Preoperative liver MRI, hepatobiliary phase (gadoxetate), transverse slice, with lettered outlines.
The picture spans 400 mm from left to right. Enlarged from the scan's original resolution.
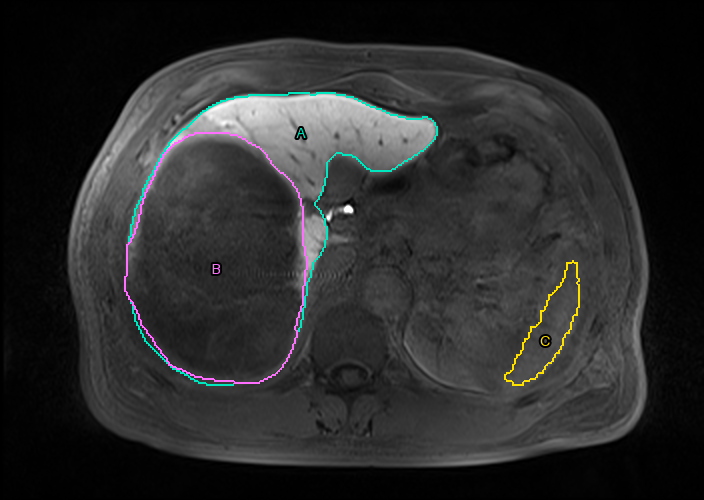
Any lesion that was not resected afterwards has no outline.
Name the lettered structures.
A: liver
B: hepatic lesion (later resected)
C: spleen